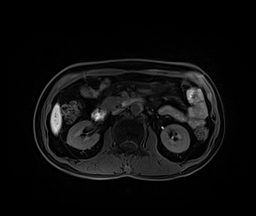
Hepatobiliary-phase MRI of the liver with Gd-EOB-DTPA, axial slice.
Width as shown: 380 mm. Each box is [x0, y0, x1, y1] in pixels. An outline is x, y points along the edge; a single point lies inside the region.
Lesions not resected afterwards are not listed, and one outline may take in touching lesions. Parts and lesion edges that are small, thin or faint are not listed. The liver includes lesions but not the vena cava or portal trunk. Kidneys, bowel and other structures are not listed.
Liver: [51, 104, 60, 132]. Right paraspinal muscle group (erector spinae): [77, 154, 121, 171]. The left paraspinal muscle group (erector spinae) occupies [131, 156, 179, 173].